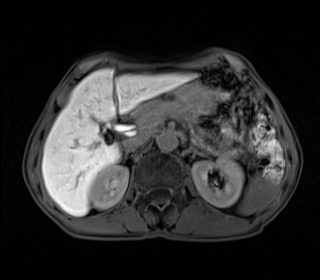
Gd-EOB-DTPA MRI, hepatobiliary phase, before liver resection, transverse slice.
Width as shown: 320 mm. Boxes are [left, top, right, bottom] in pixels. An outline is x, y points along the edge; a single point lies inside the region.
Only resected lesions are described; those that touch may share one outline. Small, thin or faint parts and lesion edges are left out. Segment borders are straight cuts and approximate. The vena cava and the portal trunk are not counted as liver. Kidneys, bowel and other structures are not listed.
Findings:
- Liver: outline 103,69 110,69 112,72 111,98 114,106 114,114 111,117 100,119 96,122 107,146 114,142 118,143 120,157 96,175 87,195 89,202 88,212 82,216 75,216 67,213 51,196 46,187 42,169 45,144 57,118 69,103 76,87 90,74 and outline 127,72 198,73 199,77 156,97 145,100 125,114 120,114 118,96 115,90 115,77
- Spleen: outline 256,177 264,177 265,180 272,186 276,194 262,208 243,213 240,210 242,200 244,199 245,192 250,188 252,181
- Right paraspinal muscle group (erector spinae): outline 128,207 132,207 141,214 152,213 155,217 154,222 147,224 145,231 125,228 123,232 85,231 76,228 71,223 72,220 91,219 101,216 107,218 113,213 120,212
- Left paraspinal muscle group (erector spinae): outline 188,206 198,206 206,212 220,217 222,219 245,221 246,226 241,230 228,233 204,233 193,231 186,233 173,233 172,230 176,225 170,224 168,222 168,215 174,210 180,213